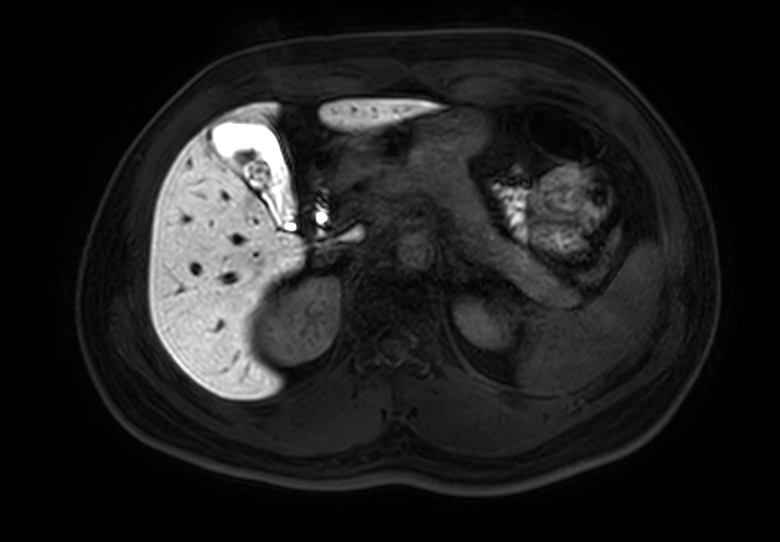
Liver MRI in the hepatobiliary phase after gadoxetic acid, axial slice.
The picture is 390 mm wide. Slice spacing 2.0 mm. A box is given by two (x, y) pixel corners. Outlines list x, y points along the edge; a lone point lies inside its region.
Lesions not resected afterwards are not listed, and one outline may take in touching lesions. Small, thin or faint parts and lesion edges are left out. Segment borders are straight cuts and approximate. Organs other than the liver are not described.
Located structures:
- Couinaud segment III: outline (356, 98) (419, 98) (445, 107) (379, 129) (342, 129) (322, 121) (320, 106) (324, 102)
- Couinaud segment IV: outline (260, 102) (273, 104) (277, 108) (277, 111) (273, 114) (271, 125) (267, 123) (224, 121) (222, 119) (222, 114) (224, 112) (229, 112) (232, 108) (237, 108) (238, 106) (253, 106)
- Couinaud segment V: outline (190, 136) (207, 144) (241, 184) (241, 189) (261, 208) (274, 232) (289, 234) (301, 244) (303, 263) (148, 291) (154, 204)
- Couinaud segment VI: outline (292, 266) (270, 277) (255, 292) (247, 314) (249, 347) (261, 365) (279, 380) (281, 391) (261, 401) (230, 401) (188, 381) (164, 353) (154, 333) (148, 313) (148, 292)
This slice passes through no resected lesion.